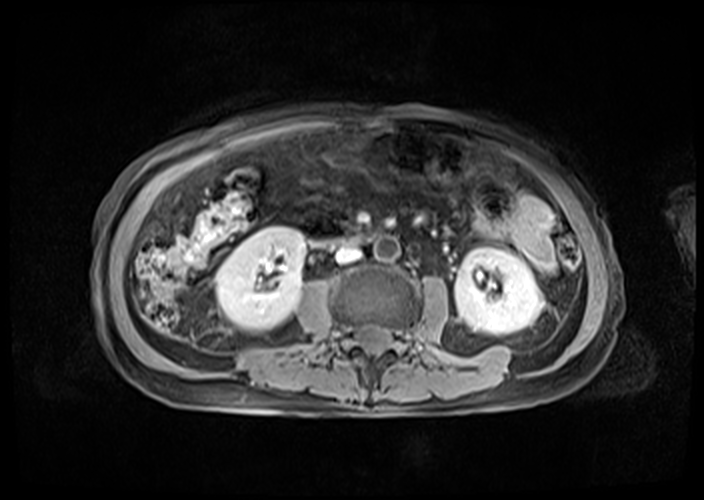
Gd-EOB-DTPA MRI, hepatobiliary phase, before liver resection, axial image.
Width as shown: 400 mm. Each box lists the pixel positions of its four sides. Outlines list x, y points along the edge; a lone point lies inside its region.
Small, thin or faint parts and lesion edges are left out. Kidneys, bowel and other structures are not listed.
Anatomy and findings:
- Right back muscle group (paraspinal): left=250, top=360, right=365, bottom=399
- Left back muscle group (paraspinal): left=378, top=364, right=501, bottom=401